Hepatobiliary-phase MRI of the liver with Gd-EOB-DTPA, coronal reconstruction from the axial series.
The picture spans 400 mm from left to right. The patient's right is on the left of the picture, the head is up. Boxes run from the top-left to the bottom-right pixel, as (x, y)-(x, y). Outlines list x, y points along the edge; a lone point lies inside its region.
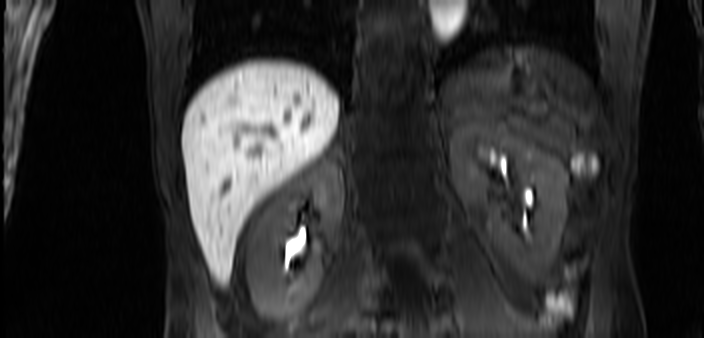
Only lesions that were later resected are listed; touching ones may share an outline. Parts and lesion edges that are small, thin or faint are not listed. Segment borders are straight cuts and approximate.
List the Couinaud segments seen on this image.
Segments 6 and 7.
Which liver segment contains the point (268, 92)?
Segment 7.
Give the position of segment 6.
Outline (186, 127) (333, 127) (329, 141) (317, 157) (311, 157) (288, 179) (282, 179) (274, 189) (269, 189) (243, 217) (235, 233) (231, 273) (226, 284) (219, 284) (216, 276) (210, 273) (210, 265) (200, 246) (186, 178).
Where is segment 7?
Outline (253, 58) (284, 58) (287, 63) (304, 63) (313, 74) (318, 74) (337, 96) (337, 125) (186, 126) (186, 112) (204, 85) (217, 74) (234, 69) (237, 63) (250, 63).